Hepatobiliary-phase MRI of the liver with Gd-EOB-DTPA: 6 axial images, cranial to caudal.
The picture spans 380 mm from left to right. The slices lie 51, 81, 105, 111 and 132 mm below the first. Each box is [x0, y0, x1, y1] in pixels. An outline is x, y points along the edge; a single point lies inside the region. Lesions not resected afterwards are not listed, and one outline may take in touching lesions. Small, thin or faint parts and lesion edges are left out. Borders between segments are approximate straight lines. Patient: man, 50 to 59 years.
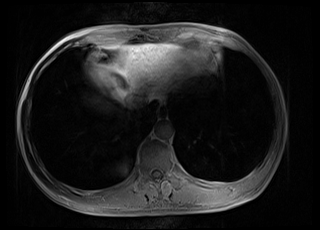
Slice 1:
Cuts segments II, IV and VIII.
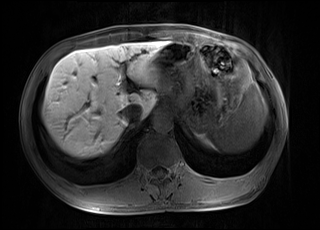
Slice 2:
Cuts segments I, III, IV, VII and VIII.
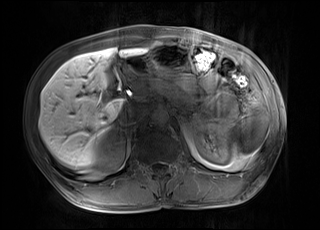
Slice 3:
Cuts segments III, IV, V and VI.
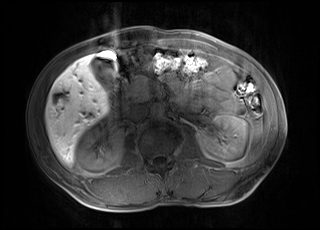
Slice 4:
Cuts segments V and VI. Focal liver lesion at [52, 88, 70, 108], in segment V, measuring 26 mm on this slice.
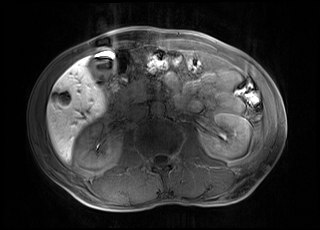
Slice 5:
Cuts segments V and VI. Focal liver lesion at [51, 90, 71, 109], in segment V, 28 mm across on this slice.
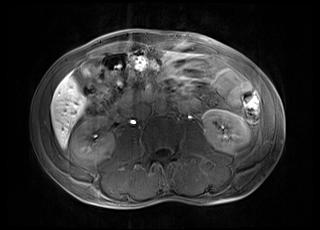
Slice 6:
Cuts the liver.
Impression: focal liver lesion in segment V, up to 28 mm across; later resected. Histology of the resected specimen: solitary necrotic nodules of the liver.